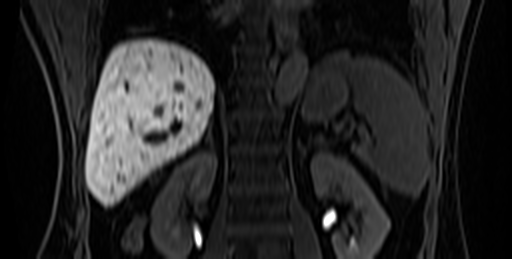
Preoperative liver MRI, hepatobiliary phase (gadoxetate), coronal reformat.
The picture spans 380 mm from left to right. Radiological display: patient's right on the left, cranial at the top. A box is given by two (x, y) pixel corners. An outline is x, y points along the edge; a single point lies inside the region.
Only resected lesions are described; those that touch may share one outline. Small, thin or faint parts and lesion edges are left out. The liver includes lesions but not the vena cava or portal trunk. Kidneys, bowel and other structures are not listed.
Findings:
- Liver: outline (143, 36) (150, 36) (152, 40) (170, 40) (173, 45) (181, 45) (183, 49) (189, 49) (195, 57) (199, 57) (207, 65) (213, 78) (213, 104) (203, 132) (188, 149) (176, 153) (156, 169) (151, 169) (113, 205) (104, 205) (92, 193) (86, 180) (86, 154) (94, 102) (104, 65) (112, 49) (123, 40) (141, 40)
- Spleen: outline (332, 53) (349, 53) (353, 61) (379, 57) (411, 86) (425, 122) (425, 168) (429, 171) (417, 193) (396, 193) (380, 172) (376, 126) (358, 104) (358, 82) (350, 69) (324, 63)
This slice passes through no resected lesion.